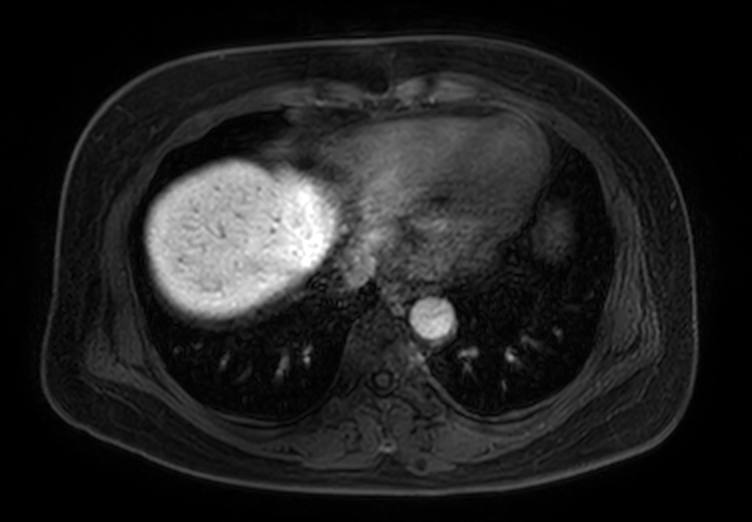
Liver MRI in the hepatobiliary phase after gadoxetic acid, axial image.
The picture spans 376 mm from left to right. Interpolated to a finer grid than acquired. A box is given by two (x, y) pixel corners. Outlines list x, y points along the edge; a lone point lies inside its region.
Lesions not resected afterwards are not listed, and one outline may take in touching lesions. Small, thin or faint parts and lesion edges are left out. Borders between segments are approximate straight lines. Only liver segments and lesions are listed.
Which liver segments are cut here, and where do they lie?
Segment 4 is seen at outline (230, 162) (247, 162) (270, 174) (289, 170) (309, 182) (331, 214) (331, 233) (325, 249) (318, 251) (312, 247) (240, 177). Segment 7 occupies outline (160, 278) (285, 278) (291, 281) (283, 289) (247, 309) (210, 315) (176, 303) (162, 287). Segment 8 lies at outline (228, 162) (286, 224) (321, 252) (319, 257) (293, 279) (158, 279) (148, 251) (148, 222) (154, 204) (188, 176).
This slice passes through no resected lesion.